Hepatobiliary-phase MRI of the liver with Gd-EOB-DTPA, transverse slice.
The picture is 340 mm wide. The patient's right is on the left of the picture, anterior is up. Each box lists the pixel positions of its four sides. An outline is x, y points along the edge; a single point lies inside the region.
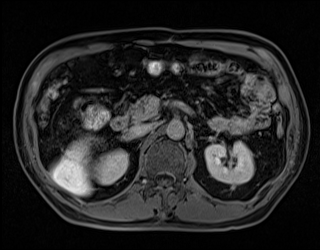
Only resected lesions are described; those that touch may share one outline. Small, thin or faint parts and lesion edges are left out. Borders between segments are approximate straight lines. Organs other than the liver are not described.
Couinaud segment VI lies at outline (75, 140) (84, 140) (88, 144) (85, 170) (93, 184) (93, 189) (87, 196) (80, 196) (66, 189) (51, 176) (53, 166).
No resected lesion lies on this slice.